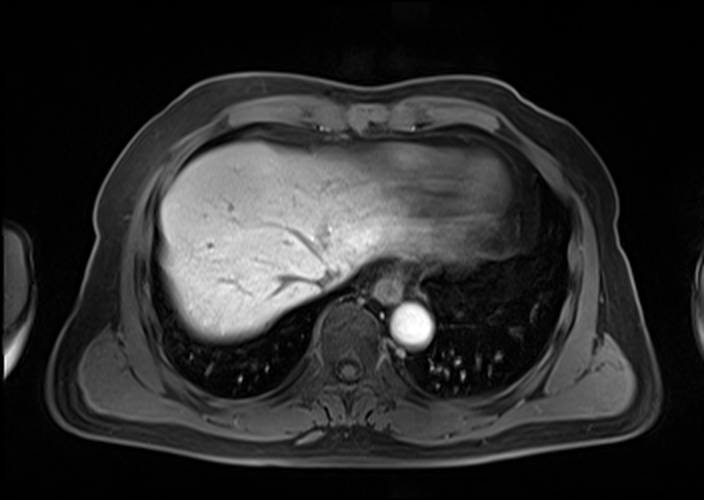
Preoperative liver MRI, hepatobiliary phase (gadoxetate), axial image.
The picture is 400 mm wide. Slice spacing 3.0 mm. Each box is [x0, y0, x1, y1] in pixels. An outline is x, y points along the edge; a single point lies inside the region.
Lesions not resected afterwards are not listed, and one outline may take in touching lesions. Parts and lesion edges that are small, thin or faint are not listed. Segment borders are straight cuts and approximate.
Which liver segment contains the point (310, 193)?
S4.
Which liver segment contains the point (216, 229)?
S8.
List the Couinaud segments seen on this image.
S2, S4, S7 and S8.
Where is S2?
Outline 350,174 373,192 377,207 381,208 385,220 385,239 365,261 352,261 346,255 350,219.
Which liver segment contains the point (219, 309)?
S7.